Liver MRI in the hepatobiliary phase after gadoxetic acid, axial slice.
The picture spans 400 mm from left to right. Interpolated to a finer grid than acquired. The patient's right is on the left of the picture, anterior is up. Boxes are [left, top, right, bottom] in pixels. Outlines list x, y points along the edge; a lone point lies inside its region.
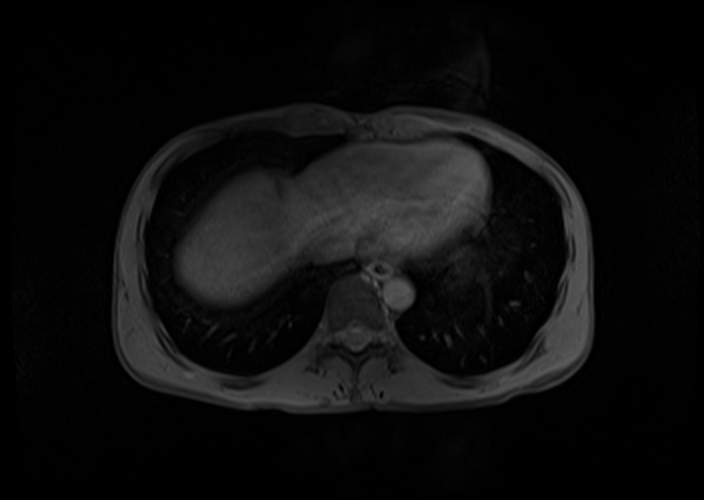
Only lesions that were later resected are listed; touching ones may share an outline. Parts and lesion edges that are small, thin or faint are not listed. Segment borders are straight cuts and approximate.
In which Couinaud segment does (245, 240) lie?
Segment VII (right posterior section, superior).
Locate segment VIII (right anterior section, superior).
(263, 210).
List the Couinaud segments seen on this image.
Segments VII and VIII.